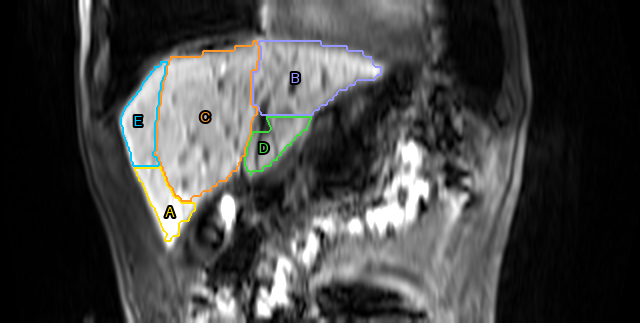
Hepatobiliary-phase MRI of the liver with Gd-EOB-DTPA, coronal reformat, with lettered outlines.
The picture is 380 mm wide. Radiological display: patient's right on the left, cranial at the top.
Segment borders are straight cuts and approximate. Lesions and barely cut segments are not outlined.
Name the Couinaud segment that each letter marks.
A: segment 5
B: segment 2
C: segment 4
D: segment 3
E: segment 8